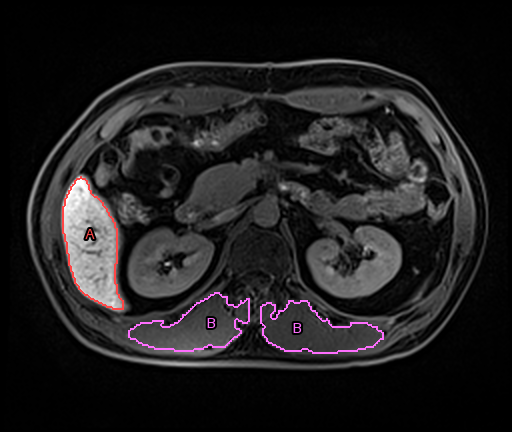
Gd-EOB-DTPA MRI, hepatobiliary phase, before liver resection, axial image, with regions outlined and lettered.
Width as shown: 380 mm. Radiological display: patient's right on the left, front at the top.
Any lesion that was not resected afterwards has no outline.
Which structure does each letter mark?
A: liver
B: paraspinal muscle group